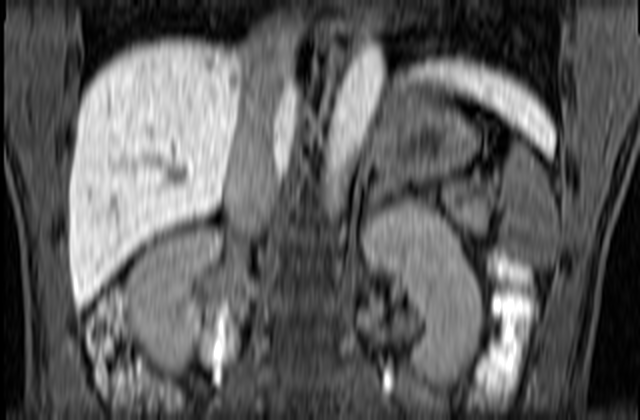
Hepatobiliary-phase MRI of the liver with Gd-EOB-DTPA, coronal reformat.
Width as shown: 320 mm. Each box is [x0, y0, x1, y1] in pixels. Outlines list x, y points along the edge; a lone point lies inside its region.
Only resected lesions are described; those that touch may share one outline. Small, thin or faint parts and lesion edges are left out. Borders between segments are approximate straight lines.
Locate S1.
Outline 285,91 296,91 297,103 289,159 283,173 279,174 274,159 274,120.
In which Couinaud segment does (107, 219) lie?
S6.
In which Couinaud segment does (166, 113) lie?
S7.
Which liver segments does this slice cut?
S1, S2, S6 and S7.
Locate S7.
Outline 147,42 204,42 207,49 228,49 235,57 237,117 222,181 72,180 78,120 86,92 100,71 114,63 117,56 124,56 127,49 144,49.